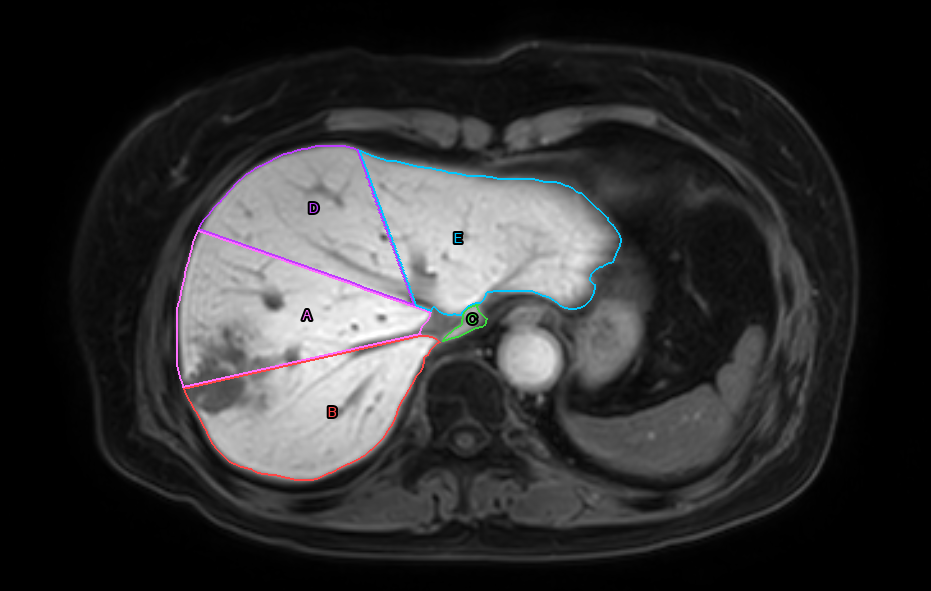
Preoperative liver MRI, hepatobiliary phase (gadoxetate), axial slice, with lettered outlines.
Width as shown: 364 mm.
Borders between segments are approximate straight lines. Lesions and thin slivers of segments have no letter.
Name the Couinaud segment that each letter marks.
A: S8
B: S7
C: S1
D: S4
E: S2